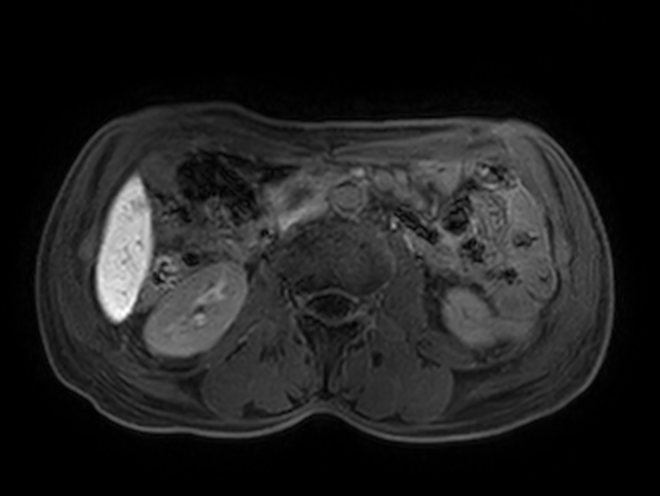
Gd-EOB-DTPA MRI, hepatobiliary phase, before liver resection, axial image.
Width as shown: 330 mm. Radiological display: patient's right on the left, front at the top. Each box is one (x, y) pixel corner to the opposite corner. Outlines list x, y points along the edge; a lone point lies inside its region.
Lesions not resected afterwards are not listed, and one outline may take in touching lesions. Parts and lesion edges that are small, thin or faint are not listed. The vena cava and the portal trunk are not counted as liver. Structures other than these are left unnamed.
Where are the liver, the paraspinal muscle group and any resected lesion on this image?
The liver occupies outline 134,178 141,184 149,212 149,257 129,311 121,319 114,319 100,299 98,262 112,208 124,186. The right paraspinal muscle group lies at outline 258,330 262,360 270,356 283,360 288,348 305,346 315,370 313,381 301,395 287,392 291,407 270,411 248,399 239,419 224,419 204,401 202,386 214,368 243,354. The left paraspinal muscle group occupies outline 384,342 400,354 419,360 426,368 445,368 451,374 449,401 437,415 404,421 399,413 370,417 358,409 358,400 350,397 342,383 344,368 356,350 369,350 373,367 383,366. The focal liver lesion is seen at outline 136,198 143,198 147,202 147,207 143,211 136,211 132,207 132,202, longest diameter 8 mm here, hypointense to the surrounding liver.